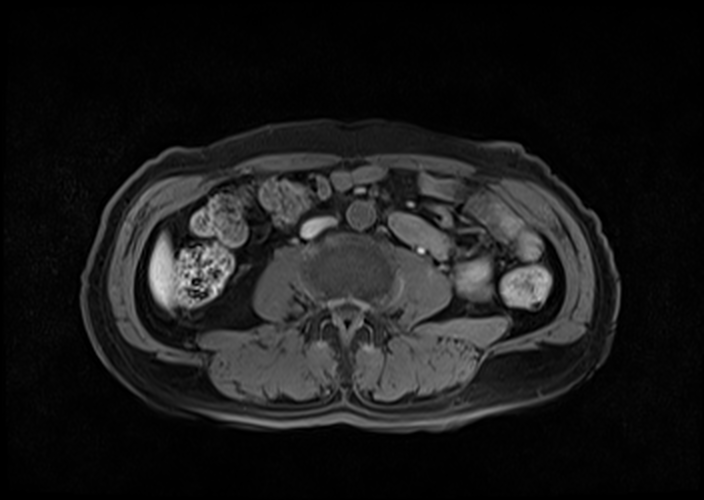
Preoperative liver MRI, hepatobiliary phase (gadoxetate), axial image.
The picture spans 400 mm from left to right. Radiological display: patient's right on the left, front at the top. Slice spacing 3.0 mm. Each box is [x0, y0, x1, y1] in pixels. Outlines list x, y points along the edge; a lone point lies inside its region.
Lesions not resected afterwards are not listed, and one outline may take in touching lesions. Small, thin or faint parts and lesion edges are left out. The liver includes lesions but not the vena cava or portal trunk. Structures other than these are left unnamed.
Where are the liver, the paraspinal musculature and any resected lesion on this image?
Liver: outline 160,234 167,234 167,241 171,250 171,291 173,293 167,307 154,297 154,290 150,281 150,256. The right paraspinal musculature is seen at outline 278,328 295,330 302,340 327,344 325,387 314,387 305,399 288,397 285,391 278,391 273,399 230,397 214,387 210,368 216,356 251,348. Left paraspinal musculature: outline 394,338 471,344 475,350 473,367 469,375 449,385 434,387 427,393 398,393 395,399 376,399 373,389 360,389 358,348 362,344 377,346 387,356 388,344.